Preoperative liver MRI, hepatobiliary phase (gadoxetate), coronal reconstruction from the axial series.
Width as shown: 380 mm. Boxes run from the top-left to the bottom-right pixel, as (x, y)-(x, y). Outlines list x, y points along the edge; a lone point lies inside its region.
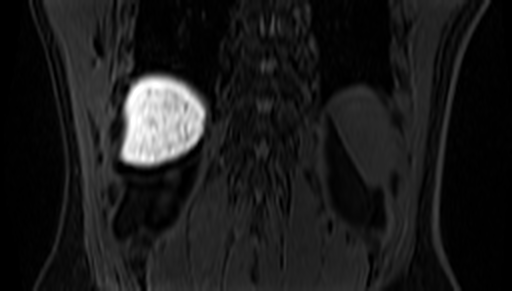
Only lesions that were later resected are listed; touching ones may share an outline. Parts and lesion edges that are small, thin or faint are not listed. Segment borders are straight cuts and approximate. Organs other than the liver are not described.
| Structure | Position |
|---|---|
| segment VI | (155, 133) |
| segment VII | (153, 92) |
No lesion that was later resected is cut by this slice.